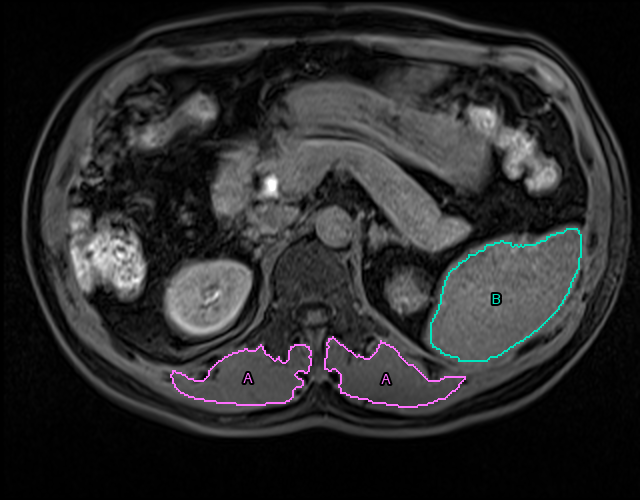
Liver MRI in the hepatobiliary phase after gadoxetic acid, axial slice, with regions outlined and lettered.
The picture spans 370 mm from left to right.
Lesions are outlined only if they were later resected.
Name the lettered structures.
A: paraspinal muscle group
B: spleen